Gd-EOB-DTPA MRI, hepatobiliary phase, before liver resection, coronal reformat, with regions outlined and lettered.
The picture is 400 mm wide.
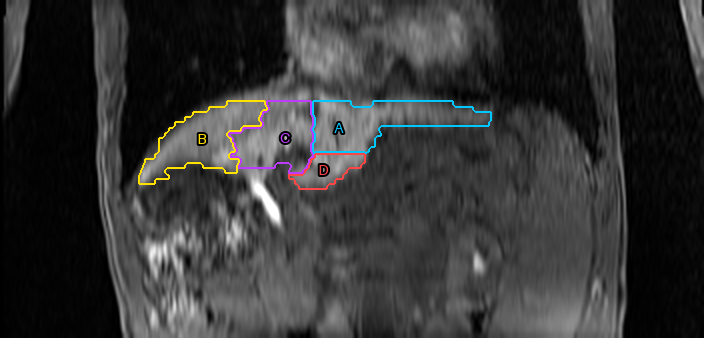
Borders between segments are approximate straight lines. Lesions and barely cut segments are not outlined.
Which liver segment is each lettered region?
A: segment II
B: segment VIII
C: segment IV
D: segment III